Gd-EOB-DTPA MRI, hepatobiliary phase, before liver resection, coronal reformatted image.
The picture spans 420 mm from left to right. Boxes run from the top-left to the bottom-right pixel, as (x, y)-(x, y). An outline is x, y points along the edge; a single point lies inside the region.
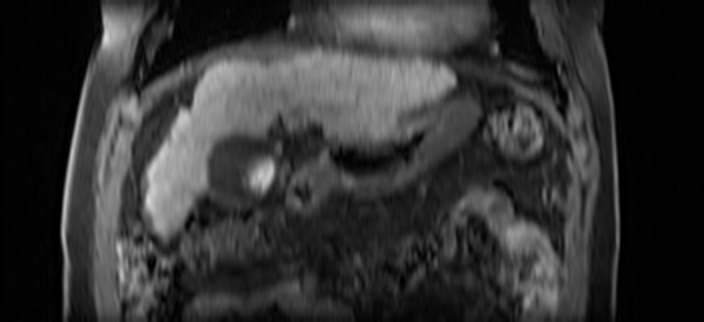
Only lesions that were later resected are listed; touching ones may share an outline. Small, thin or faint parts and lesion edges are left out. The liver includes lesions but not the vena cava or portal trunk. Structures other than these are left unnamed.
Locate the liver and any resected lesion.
The liver lies at outline (225, 55) (252, 65) (271, 65) (275, 55) (424, 55) (428, 65) (454, 70) (455, 84) (436, 100) (403, 110) (388, 130) (363, 130) (356, 140) (285, 130) (281, 116) (264, 135) (217, 135) (207, 152) (205, 184) (183, 225) (154, 230) (152, 212) (144, 209) (148, 167) (178, 112) (192, 109) (208, 66).
No resected lesion lies on this slice.